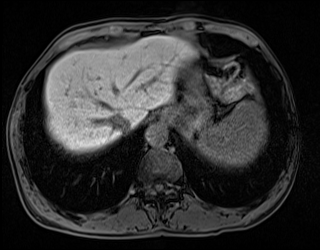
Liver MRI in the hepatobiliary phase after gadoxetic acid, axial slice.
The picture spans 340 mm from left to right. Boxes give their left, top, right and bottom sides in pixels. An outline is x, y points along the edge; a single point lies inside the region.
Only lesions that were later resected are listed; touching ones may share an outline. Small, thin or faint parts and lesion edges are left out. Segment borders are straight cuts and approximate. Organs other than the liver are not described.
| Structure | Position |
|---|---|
| segment 1 | left=118, top=107, right=146, bottom=126 |
| segment 2 | left=116, top=36, right=196, bottom=110 |
| segment 4 | outline (111, 48) (115, 48) (116, 50) (121, 104) (123, 107) (118, 110) (113, 109) (89, 94) (53, 66) (63, 56) (74, 51) |
| segment 7 | left=49, top=122, right=118, bottom=151 |
| segment 8 | outline (52, 67) (89, 95) (116, 111) (100, 121) (48, 126) (45, 88) |